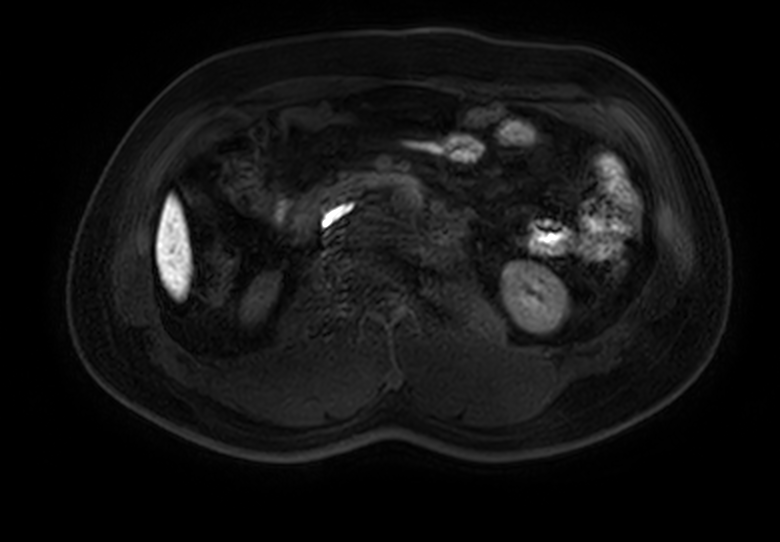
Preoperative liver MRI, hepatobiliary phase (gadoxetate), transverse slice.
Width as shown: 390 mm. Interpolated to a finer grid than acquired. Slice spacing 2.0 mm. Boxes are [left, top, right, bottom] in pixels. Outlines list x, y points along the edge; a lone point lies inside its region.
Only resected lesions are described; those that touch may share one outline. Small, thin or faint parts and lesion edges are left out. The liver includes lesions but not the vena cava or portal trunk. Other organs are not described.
Findings:
- Liver: outline 168,192 179,196 189,228 189,255 193,262 189,293 181,303 168,295 156,265 160,206
- Right paraspinal musculature: outline 310,340 341,340 383,348 387,373 365,405 329,421 296,423 254,415 234,399 232,382 236,378
- Left paraspinal musculature: outline 400,322 409,322 426,338 449,334 500,352 549,362 555,368 555,389 531,417 519,423 470,425 463,419 442,415 418,399 410,385 410,374 398,349